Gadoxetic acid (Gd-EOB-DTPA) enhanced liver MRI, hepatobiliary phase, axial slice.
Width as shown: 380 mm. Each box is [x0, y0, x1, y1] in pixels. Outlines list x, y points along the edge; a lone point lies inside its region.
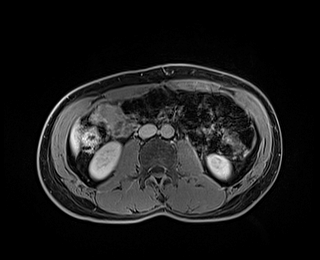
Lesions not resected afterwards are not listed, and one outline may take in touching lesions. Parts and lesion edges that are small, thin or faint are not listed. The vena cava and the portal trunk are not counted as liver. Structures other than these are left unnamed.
The liver is seen at (74, 145). The right paraspinal muscle group (erector spinae) is seen at [97, 181, 157, 212]. The left paraspinal muscle group (erector spinae) lies at [165, 180, 224, 210].
No lesion that was later resected is cut by this slice.